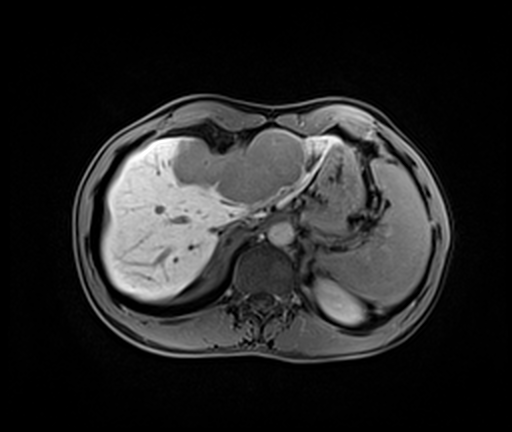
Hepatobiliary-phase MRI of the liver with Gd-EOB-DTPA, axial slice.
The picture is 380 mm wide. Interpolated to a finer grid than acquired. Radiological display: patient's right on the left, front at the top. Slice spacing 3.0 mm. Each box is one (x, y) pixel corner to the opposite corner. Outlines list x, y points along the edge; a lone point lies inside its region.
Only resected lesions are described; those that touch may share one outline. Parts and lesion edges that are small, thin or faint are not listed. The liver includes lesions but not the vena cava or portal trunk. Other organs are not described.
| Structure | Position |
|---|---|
| liver | outline 266,130 283,130 300,140 331,136 335,141 309,166 311,175 307,183 289,199 244,207 235,217 216,227 217,239 209,259 177,293 161,299 140,299 116,287 102,257 102,238 110,223 108,190 126,160 166,138 199,138 212,154 223,156 247,148 256,134 |
| spleen | outline 376,160 395,164 411,178 429,216 429,259 413,289 395,301 370,301 356,295 322,263 324,256 339,256 363,250 386,219 388,210 392,209 392,200 370,173 370,166 |
| focal liver lesion | outline 266,130 283,130 303,142 303,175 293,185 282,185 263,201 238,203 224,197 215,187 182,183 174,175 174,156 182,140 203,140 214,156 231,156 247,148 256,134; longest diameter 99 mm here; hypointense to the surrounding liver |